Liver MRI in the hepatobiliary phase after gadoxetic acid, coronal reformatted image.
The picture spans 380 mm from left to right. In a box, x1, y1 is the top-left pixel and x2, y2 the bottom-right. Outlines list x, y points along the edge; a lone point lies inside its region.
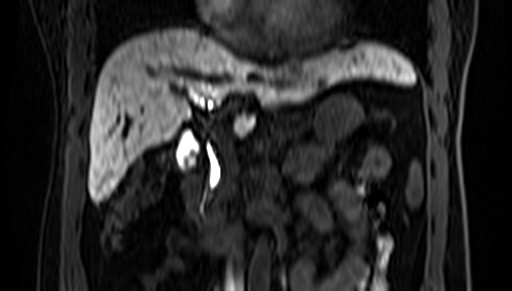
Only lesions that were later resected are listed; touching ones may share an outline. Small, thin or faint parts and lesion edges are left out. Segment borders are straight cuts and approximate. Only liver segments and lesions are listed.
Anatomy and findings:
- S1: outline 239,113 252,113 255,118 251,132 247,132 245,136 238,136 234,132 234,118
- S2: outline 361,44 380,44 403,57 413,73 413,83 397,84 389,76 370,72 321,84 308,96 257,96 244,88 246,81 260,81 268,65 280,61 302,65 312,57 348,53
- S3: outline 260,97 301,97 301,99 300,100 277,100 274,104 263,104
- S4: outline 203,36 206,40 214,40 216,44 220,44 235,61 241,61 245,65 247,71 243,88 231,88 228,92 210,91 210,77 206,71 202,47
- S5: outline 95,105 187,105 189,110 189,116 185,116 179,122 175,132 167,140 161,140 159,144 149,144 132,161 128,161 113,188 98,201 94,200 88,184 92,156 90,126
- S8: outline 157,28 190,28 201,37 209,88 199,88 196,92 183,88 181,95 187,104 96,104 100,73 108,57 125,40 131,40 141,32 155,32
- Lesion: x1=266 y1=61 x2=301 y2=84; in S2; measuring 29 mm on this slice; darker than the surrounding parenchyma